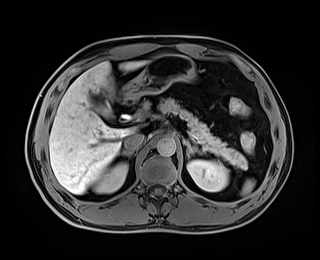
Gadoxetic acid (Gd-EOB-DTPA) enhanced liver MRI, hepatobiliary phase, axial image.
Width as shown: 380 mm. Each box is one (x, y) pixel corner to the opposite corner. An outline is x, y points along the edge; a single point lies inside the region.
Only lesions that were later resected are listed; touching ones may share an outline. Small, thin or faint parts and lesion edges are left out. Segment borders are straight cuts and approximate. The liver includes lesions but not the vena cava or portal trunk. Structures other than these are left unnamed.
The liver lies at outline 103,62 108,62 110,65 110,85 107,88 103,86 96,86 88,91 87,98 90,109 108,127 125,130 126,134 122,138 115,155 100,170 97,176 85,187 81,193 74,193 61,184 54,173 50,159 50,134 58,107 69,87 83,73 and outline 132,61 146,61 146,62 141,66 139,66 134,69 128,69 127,70 120,67 120,64 125,62 131,62. The spleen lies at outline 248,179 252,179 254,185 246,195 242,195 241,192 243,189 243,186. The right back muscle group (paraspinal) is seen at outline 131,197 135,197 137,199 142,210 145,210 149,204 154,206 155,211 152,214 148,214 149,218 146,221 103,222 92,219 84,214 83,210 85,209 108,209. Left back muscle group (paraspinal): outline 180,199 186,199 203,208 212,210 231,210 232,214 228,219 218,222 188,221 177,223 170,221 167,219 169,214 164,213 162,207 165,203 168,203 174,209 178,206.
No lesion that was later resected is cut by this slice.